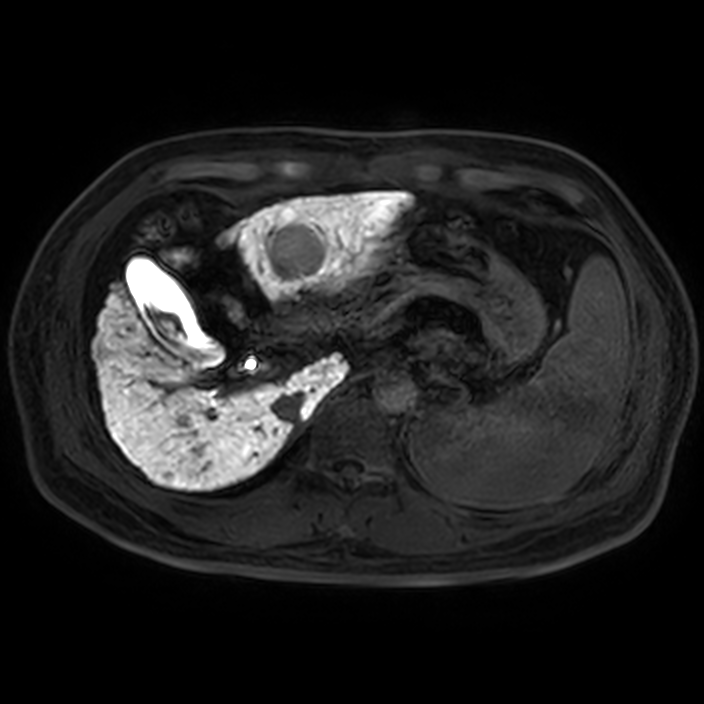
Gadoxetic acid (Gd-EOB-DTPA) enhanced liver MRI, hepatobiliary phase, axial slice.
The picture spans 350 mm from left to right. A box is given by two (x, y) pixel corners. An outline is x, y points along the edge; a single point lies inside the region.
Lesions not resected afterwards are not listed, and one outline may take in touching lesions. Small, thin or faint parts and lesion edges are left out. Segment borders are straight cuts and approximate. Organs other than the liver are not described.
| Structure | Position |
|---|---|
| Couinaud segment I | (315, 381) |
| Couinaud segment III | (329, 239) |
| Couinaud segment V | (142, 393) |
| Couinaud segment VI | (212, 452) |
| hepatic lesion | (268, 224)-(325, 281); lying in Couinaud segment III; 30 mm across on this slice; hypointense relative to the liver |